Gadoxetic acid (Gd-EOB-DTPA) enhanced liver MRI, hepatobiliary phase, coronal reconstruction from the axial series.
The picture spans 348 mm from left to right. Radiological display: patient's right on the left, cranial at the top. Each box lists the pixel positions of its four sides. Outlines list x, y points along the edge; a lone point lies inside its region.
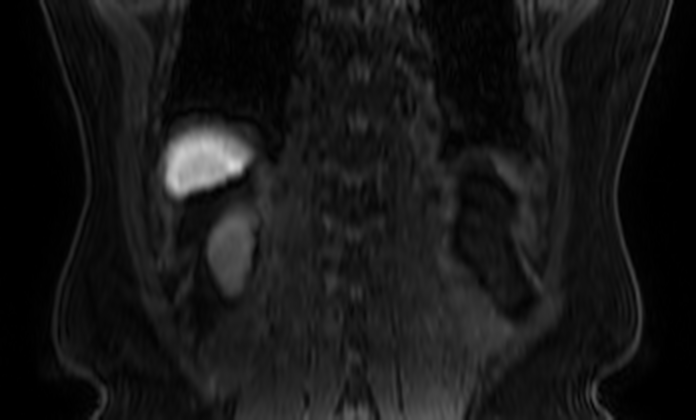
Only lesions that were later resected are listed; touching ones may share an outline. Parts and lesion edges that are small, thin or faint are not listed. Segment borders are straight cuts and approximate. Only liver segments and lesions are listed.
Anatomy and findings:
- Couinaud segment VI: (183, 175)
- Couinaud segment VII: (198, 145)
This slice passes through no resected lesion.